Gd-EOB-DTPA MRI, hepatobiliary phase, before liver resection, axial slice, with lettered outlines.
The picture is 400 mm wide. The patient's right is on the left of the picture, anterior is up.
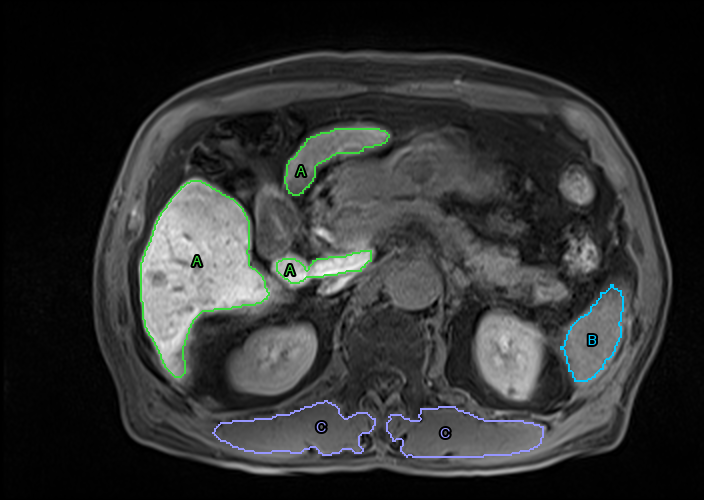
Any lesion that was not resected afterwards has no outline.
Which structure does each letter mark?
A: liver
B: spleen
C: paraspinal muscle group (erector spinae)